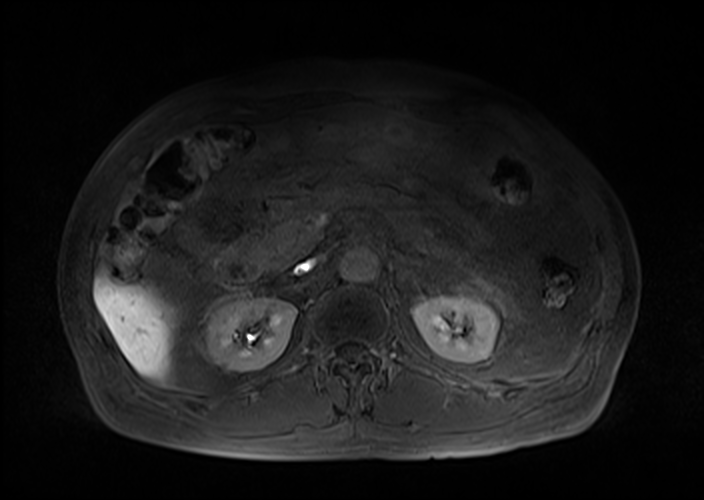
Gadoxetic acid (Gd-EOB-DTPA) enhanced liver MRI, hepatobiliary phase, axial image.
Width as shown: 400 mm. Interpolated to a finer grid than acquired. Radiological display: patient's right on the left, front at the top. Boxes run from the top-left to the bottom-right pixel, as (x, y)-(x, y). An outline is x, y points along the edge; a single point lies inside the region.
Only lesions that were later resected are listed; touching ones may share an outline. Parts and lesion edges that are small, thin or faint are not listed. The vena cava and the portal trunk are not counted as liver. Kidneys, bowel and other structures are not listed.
{"liver": "(94, 268)-(175, 383)", "right back muscle group (paraspinal)": "(208, 372)-(343, 433)", "left back muscle group (paraspinal)": "(360, 370)-(501, 431)"}